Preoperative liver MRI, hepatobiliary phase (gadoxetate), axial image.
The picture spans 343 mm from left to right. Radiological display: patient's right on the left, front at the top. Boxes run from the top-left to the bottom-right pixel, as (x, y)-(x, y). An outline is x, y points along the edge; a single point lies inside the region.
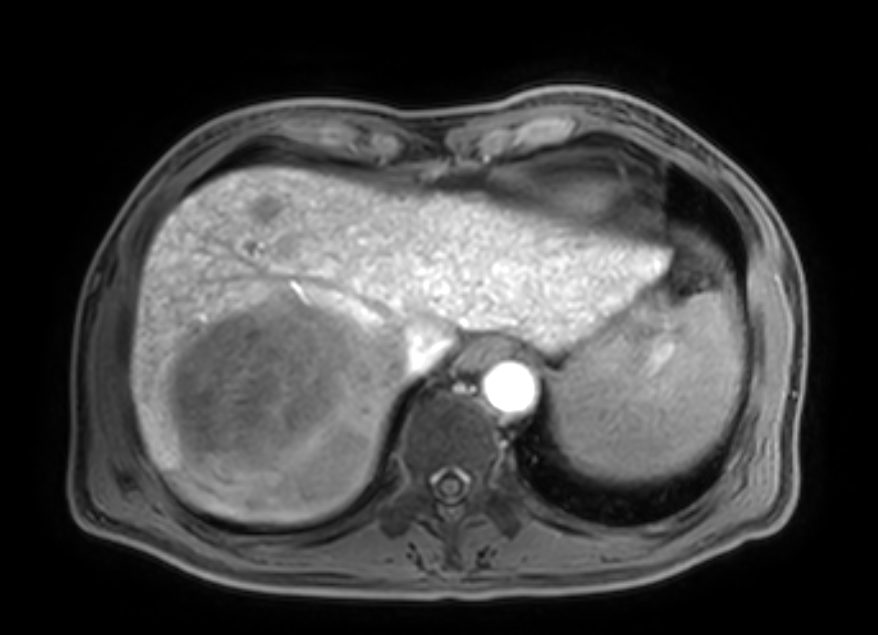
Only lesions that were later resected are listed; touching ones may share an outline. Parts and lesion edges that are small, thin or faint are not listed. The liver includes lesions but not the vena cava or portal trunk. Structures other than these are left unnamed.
The liver lies at (131, 162)-(670, 526). The spleen is seen at outline (701, 295) (724, 305) (737, 350) (737, 387) (718, 432) (684, 460) (661, 468) (639, 472) (585, 460) (569, 445) (565, 433) (569, 415) (581, 403) (626, 396) (650, 372) (661, 369) (666, 357) (678, 352) (689, 309). Focal liver lesion 1 occupies (155, 293)-(409, 514), longest diameter 100 mm here, darker than the surrounding parenchyma. Focal liver lesion 2 is seen at (250, 196)-(283, 222), 14 mm across on this slice, hypointense to the surrounding liver.